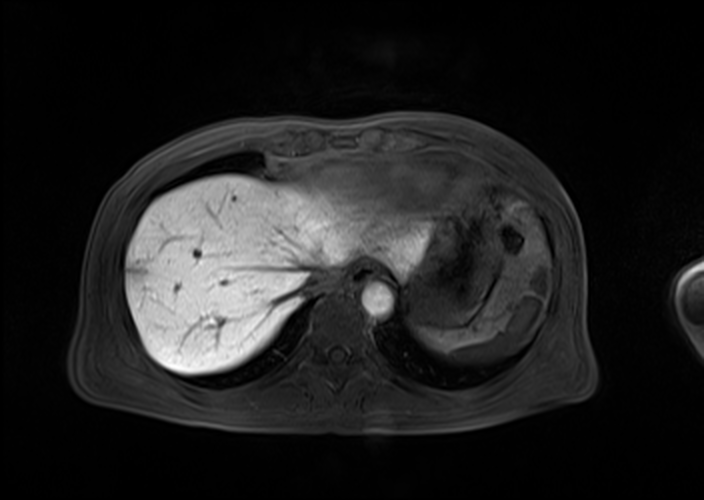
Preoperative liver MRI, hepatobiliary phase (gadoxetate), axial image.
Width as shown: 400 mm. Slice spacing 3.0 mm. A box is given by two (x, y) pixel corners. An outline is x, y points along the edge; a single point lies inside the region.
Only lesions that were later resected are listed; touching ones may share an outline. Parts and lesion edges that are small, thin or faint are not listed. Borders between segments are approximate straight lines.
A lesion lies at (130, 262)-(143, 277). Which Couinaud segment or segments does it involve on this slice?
Segment VIII.
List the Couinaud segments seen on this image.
Segments II, IV, VII and VIII.
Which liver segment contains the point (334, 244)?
Segment II (left lateral section, superior).
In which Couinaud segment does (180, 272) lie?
Segment VIII (right anterior section, superior).
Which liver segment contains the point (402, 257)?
Segment II (left lateral section, superior).